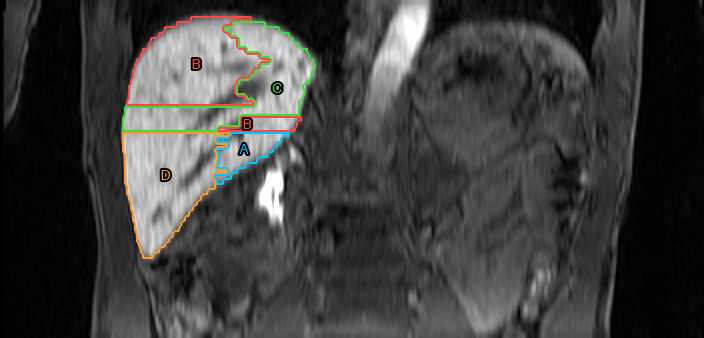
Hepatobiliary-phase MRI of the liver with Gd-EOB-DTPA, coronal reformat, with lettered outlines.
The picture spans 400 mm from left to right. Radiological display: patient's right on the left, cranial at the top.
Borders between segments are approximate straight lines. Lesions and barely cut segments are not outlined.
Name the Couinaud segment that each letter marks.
A: segment V (right anterior section, inferior)
B: segment VIII (right anterior section, superior)
C: segment VII (right posterior section, superior)
D: segment VI (right posterior section, inferior)